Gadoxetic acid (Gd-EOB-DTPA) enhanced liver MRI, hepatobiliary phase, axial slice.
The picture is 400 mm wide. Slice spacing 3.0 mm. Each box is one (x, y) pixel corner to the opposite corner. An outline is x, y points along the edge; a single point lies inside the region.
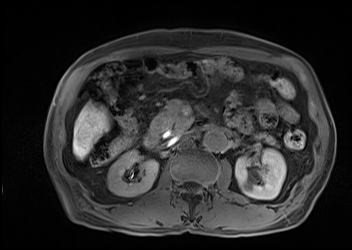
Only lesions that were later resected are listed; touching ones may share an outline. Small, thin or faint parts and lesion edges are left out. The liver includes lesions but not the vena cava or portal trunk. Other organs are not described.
Liver: (74, 102) to (108, 157). The right paraspinal muscle group (erector spinae) is seen at (110, 197) to (187, 226). The left paraspinal muscle group (erector spinae) lies at (194, 201) to (273, 228).
This slice passes through no resected lesion.